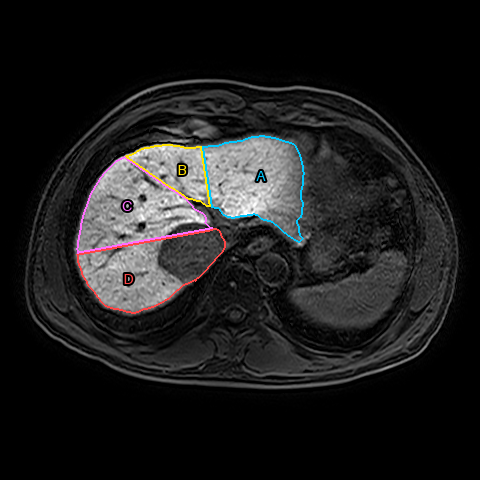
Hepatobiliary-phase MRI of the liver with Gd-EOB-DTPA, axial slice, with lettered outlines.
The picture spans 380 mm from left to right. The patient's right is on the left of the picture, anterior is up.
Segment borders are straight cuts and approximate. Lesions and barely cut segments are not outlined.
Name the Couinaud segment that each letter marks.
A: segment II
B: segment IV
C: segment VIII
D: segment VII